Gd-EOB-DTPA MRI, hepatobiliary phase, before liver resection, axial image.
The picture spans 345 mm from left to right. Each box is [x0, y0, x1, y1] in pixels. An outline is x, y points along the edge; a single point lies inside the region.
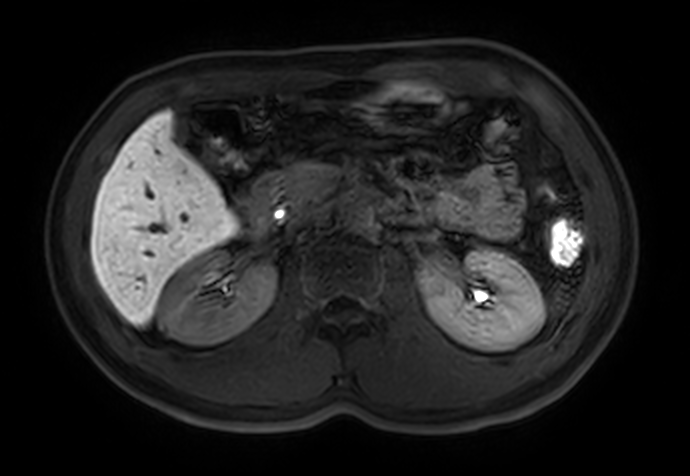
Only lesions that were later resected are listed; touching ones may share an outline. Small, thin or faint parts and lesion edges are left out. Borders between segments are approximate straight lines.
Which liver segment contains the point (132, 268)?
Segment 6.
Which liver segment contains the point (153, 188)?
Segment 5.
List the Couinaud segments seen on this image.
Segments 5 and 6.